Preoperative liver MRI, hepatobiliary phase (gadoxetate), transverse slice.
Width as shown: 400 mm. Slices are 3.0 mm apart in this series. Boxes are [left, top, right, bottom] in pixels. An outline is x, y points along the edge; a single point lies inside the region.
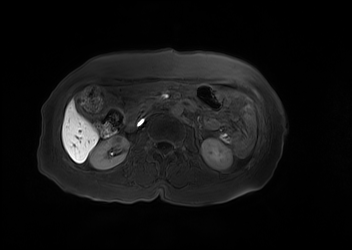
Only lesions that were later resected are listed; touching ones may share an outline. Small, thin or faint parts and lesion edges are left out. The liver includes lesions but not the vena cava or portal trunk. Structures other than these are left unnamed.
The liver occupies outline 72,99 74,99 75,110 96,130 98,134 98,140 82,162 77,162 72,159 62,138 65,111 68,103. The right paraspinal muscle group is seen at (145, 175). Left paraspinal muscle group: (181, 175).